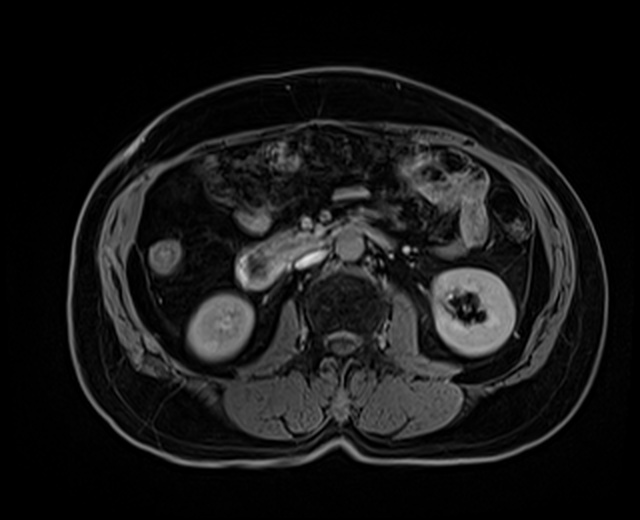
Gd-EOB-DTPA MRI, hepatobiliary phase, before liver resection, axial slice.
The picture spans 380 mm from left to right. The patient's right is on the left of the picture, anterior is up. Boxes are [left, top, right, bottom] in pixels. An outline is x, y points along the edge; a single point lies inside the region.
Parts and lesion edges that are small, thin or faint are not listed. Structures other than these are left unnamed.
The right back muscle group (paraspinal) lies at outline 322,372 335,376 335,393 327,407 323,406 323,423 311,431 290,431 287,439 264,439 242,431 228,413 226,394 234,384 265,384 301,376 309,386. The left back muscle group (paraspinal) is seen at outline 362,370 375,372 380,382 393,376 406,382 453,386 461,392 461,407 451,421 407,437 396,437 396,434 403,432 410,425 409,421 387,433 362,429 358,398 350,391 354,376.